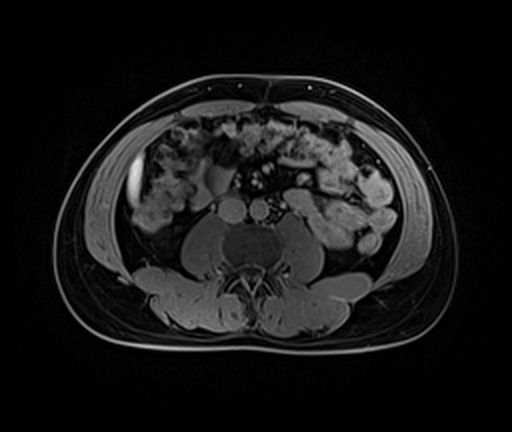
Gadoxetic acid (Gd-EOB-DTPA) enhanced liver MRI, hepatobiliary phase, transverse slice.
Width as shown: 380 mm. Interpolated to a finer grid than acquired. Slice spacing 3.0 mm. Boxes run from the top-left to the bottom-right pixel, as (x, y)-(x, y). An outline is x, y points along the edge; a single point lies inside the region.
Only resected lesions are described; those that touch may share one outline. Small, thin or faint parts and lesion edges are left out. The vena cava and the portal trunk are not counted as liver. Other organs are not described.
Anatomy and findings:
- Liver: (130, 160)-(141, 199)
- Right paraspinal muscle group (erector spinae): (150, 282)-(243, 331)
- Left paraspinal muscle group (erector spinae): (262, 290)-(349, 335)